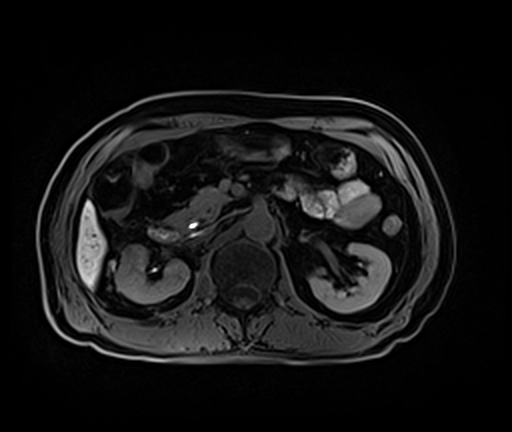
Liver MRI in the hepatobiliary phase after gadoxetic acid, transverse slice.
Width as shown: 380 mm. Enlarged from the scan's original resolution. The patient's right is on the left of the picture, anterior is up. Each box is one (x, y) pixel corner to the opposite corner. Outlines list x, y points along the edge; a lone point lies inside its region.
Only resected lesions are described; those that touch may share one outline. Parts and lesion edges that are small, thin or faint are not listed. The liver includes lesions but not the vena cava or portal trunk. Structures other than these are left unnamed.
The liver lies at (78, 202) to (105, 287). The right paraspinal muscle group is seen at (100, 306) to (241, 353). The left paraspinal muscle group occupies (252, 308) to (365, 351).